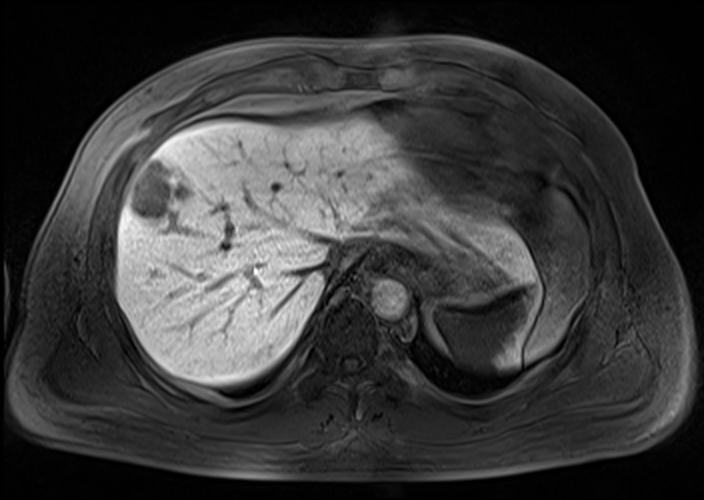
Liver MRI in the hepatobiliary phase after gadoxetic acid, axial image.
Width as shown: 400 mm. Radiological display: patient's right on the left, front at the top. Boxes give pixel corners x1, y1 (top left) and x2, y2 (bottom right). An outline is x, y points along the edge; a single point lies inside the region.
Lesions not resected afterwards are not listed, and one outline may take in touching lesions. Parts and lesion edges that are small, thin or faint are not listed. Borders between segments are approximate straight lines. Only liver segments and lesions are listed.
Segment II (left lateral section, superior) lies at (370, 189). Segment IV (left medial section): (278, 170). Segment VII (right posterior section, superior) lies at (226, 336). Segment VIII (right anterior section, superior) lies at (179, 234). The liver lesion is seen at x1=128 y1=160 x2=191 y2=223, lying in segment VIII, measuring 38 mm on this slice, darker than the surrounding parenchyma.